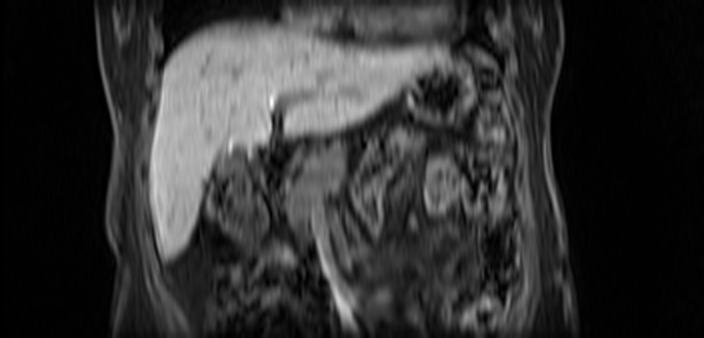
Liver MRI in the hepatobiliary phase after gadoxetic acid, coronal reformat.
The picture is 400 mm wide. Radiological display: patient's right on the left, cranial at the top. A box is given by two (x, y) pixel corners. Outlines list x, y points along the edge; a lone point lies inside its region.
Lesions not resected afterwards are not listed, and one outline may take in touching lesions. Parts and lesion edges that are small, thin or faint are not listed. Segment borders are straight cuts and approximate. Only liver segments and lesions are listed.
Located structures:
- Segment II (left lateral section, superior): outline (313, 47) (329, 48) (331, 53) (360, 53) (363, 58) (412, 58) (415, 63) (426, 63) (427, 67) (411, 73) (393, 98) (385, 99) (382, 105) (301, 105) (298, 96) (302, 88) (304, 48)
- Segment III (left lateral section, inferior): outline (299, 105) (379, 106) (379, 109) (367, 115) (365, 120) (355, 120) (352, 126) (339, 126) (336, 131) (305, 131) (302, 136) (285, 136) (286, 112)
- Segment IV (left medial section): outline (245, 26) (256, 26) (259, 32) (288, 32) (313, 43) (303, 48) (297, 99) (275, 101) (268, 142) (233, 142) (228, 135) (232, 117) (224, 114) (222, 96) (236, 83) (244, 61)
- Segment V (right anterior section, inferior): outline (152, 132) (227, 132) (231, 138) (230, 142) (221, 143) (219, 157) (213, 159) (207, 178) (203, 180) (199, 209) (189, 233) (189, 246) (181, 247) (172, 258) (160, 257) (156, 241) (148, 172)
- Segment VIII (right anterior section, superior): outline (209, 26) (243, 27) (243, 61) (235, 83) (231, 83) (227, 93) (221, 96) (225, 107) (223, 114) (231, 117) (231, 125) (227, 131) (152, 131) (154, 117) (160, 109) (162, 75) (168, 59) (189, 37) (206, 32)